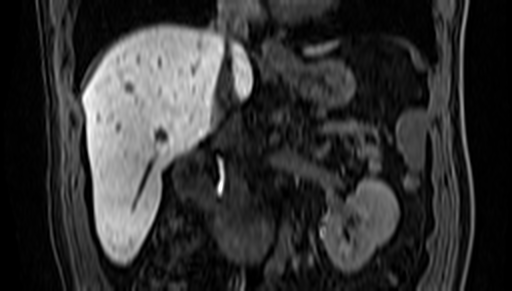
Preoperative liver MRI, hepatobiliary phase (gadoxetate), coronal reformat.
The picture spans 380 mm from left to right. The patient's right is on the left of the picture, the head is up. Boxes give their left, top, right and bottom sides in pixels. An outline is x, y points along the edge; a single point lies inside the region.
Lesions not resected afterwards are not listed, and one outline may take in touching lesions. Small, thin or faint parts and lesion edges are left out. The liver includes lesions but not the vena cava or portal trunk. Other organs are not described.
{"liver": "box left=82, top=24, right=223, bottom=262 and box left=230, top=44, right=253, bottom=100 and point (320, 48)", "spleen": "left=398, top=109, right=425, bottom=173"}